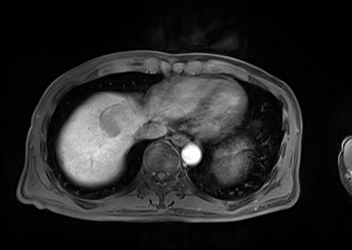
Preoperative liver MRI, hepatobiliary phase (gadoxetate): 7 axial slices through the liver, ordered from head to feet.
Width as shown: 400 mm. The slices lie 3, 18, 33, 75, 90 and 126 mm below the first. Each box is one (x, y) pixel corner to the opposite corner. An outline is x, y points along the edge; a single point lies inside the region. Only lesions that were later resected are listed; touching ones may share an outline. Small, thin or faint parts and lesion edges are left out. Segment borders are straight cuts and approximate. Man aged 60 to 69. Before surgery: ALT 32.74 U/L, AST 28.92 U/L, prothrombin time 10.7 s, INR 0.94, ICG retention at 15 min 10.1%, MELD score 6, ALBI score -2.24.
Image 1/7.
Cuts segments 4, 7 and 8. Liver lesion at (99, 104) to (130, 137), located in segment 8 with extension into segment 4, longest diameter 40 mm here.
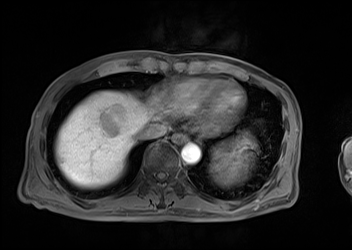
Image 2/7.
Cuts segments 4, 7 and 8. Liver lesion at (100, 104) to (127, 137), lying in segments 4 and 8, 40 mm across on this slice.
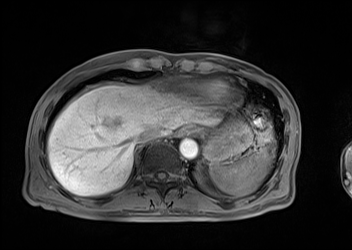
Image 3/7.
Cuts segments 2, 4, 7 and 8. Liver lesion at (102, 115) to (122, 129), lying in segment 8, partly also segment 4, longest diameter 24 mm here, hypointense to the surrounding liver.
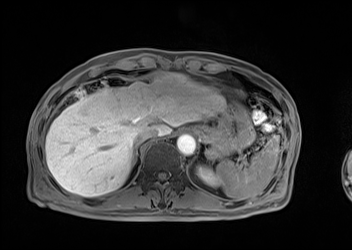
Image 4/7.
Cuts segments 1, 2, 4, 7 and 8.
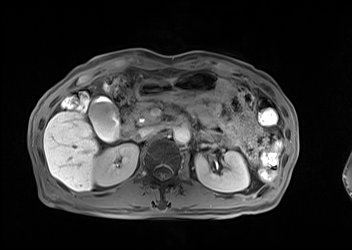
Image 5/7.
Cuts segments 5 and 6.
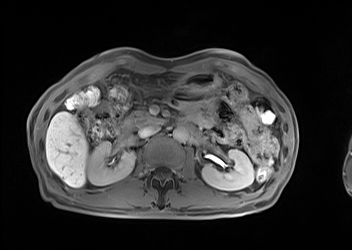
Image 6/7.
Cuts segments 5 and 6.
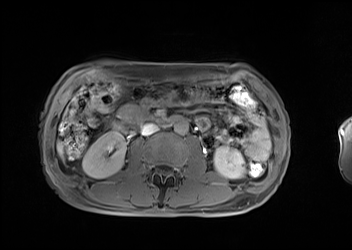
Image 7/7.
Cuts segment 6.
Impression: liver lesion in segment 8, extending into segment 4, up to 40 mm across; later resected. Histology of the resected specimen: hepatocellular carcinoma. Pathology of the surrounding liver: fibrosis or cirrhosis.
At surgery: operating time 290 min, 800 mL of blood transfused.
No post-hepatectomy liver failure of grade B or C was recorded.